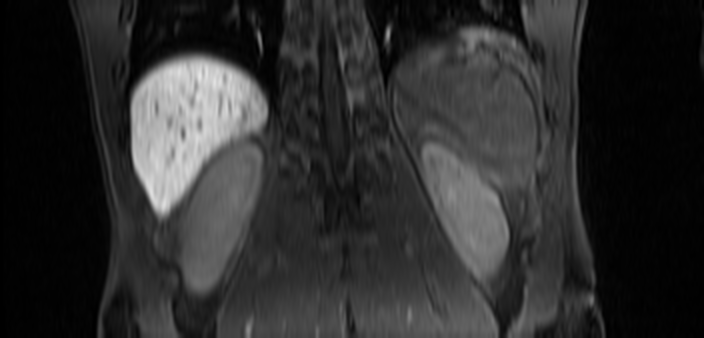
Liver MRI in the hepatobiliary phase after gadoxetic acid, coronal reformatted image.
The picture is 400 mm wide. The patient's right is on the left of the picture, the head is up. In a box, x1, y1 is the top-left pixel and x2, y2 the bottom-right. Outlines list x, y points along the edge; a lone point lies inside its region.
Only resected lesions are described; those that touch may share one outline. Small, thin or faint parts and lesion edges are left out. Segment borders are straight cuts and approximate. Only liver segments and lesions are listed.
On this slice:
- Segment VI: outline 132,111 267,111 267,114 256,131 249,131 246,136 231,136 228,142 215,147 209,157 203,159 183,194 161,216 154,209 146,186 134,167
- Segment VII: outline 196,54 199,58 216,58 219,63 230,63 233,69 246,74 251,83 257,85 267,110 132,110 138,85 147,74 158,69 161,63 170,63 173,58 194,58
This slice passes through no resected lesion.